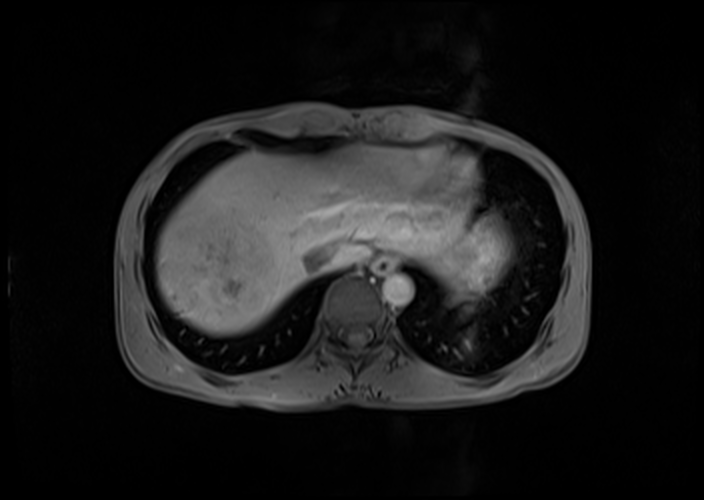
Gd-EOB-DTPA MRI, hepatobiliary phase, before liver resection, transverse slice.
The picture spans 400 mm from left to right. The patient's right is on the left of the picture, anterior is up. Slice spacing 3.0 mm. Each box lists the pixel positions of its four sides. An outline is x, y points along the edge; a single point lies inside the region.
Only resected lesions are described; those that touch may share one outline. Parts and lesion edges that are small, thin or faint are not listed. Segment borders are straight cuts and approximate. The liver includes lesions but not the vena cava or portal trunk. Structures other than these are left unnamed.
The liver lies at left=160, top=156, right=375, bottom=329 and left=322, top=244, right=369, bottom=273. The hepatic lesion occupies left=172, top=206, right=269, bottom=311, lying in segment VII, 62 mm across on this slice.